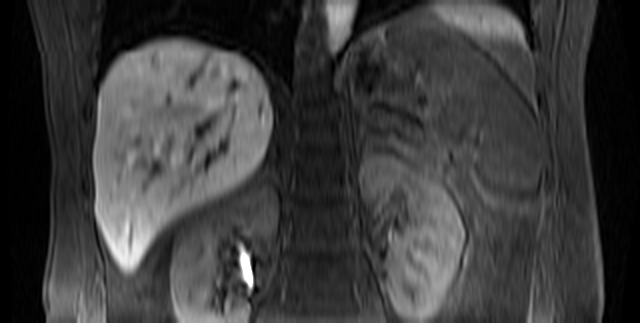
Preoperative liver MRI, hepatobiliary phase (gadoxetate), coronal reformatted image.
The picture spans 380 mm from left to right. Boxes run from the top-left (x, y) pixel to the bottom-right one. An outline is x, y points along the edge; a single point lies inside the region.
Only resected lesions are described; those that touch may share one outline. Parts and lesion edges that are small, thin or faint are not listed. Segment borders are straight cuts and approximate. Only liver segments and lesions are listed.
Couinaud segment II lies at (470, 22). Couinaud segment VI: outline 269,112 271,121 265,147 245,178 239,178 222,194 215,194 212,199 205,199 202,204 185,209 182,214 175,214 151,237 133,270 123,271 96,219 94,144 98,113. Couinaud segment VII is seen at outline 149,41 198,41 209,51 234,51 261,78 269,111 98,112 100,88 114,62 118,62 125,51 140,51. Liver lesion: outline 159,133 193,134 189,139 193,147 183,150 189,155 184,168 163,168 156,162 152,139 157,138, lying in Couinaud segment VI, longest diameter 27 mm here.